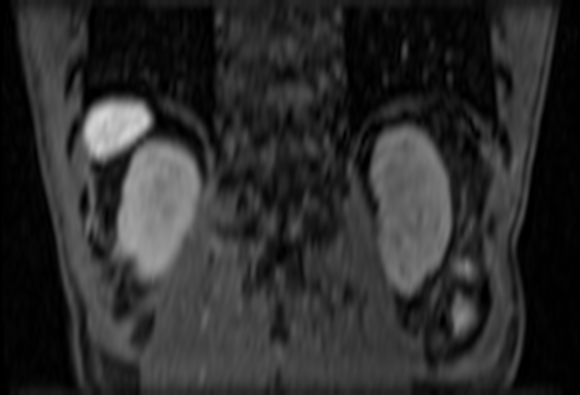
Hepatobiliary-phase MRI of the liver with Gd-EOB-DTPA, coronal reformatted image.
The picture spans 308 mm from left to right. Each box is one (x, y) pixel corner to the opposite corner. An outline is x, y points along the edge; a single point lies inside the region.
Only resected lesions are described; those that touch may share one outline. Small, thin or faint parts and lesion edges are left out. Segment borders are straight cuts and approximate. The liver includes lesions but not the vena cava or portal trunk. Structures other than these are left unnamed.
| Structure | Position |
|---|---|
| liver | outline 109,99 136,99 149,113 149,123 130,144 123,144 120,150 107,150 104,157 97,157 84,136 86,120 97,105 106,105 |
No lesion that was later resected is cut by this slice.